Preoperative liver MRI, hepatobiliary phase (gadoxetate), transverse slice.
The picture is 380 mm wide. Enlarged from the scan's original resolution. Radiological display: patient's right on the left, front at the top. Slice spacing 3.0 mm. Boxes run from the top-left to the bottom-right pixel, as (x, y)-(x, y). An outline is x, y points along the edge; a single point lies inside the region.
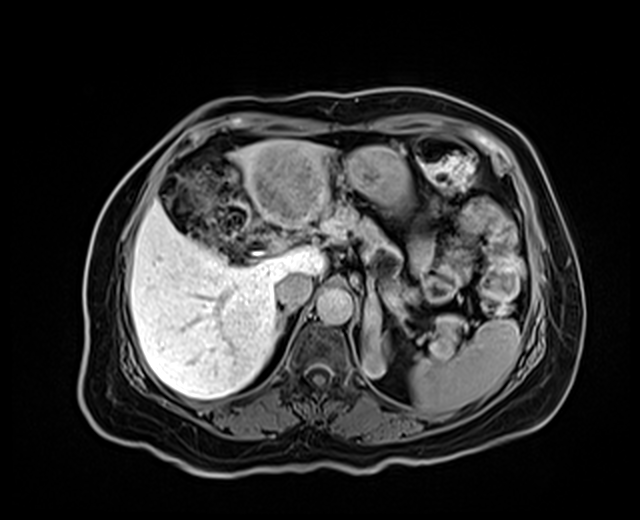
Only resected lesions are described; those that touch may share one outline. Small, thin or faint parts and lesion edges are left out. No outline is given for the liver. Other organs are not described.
{"spleen": "(412, 320)-(517, 409)", "hepatic lesion": "(252, 140)-(331, 225); measuring 53 mm on this slice"}